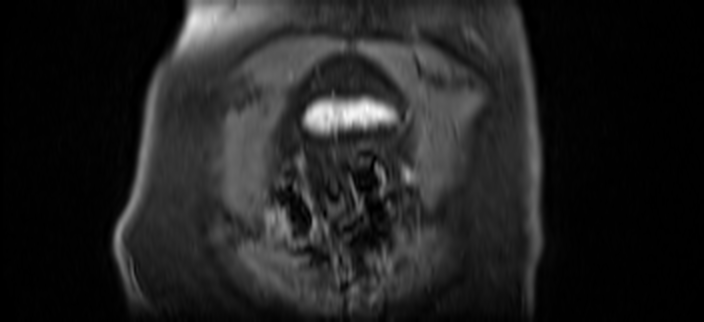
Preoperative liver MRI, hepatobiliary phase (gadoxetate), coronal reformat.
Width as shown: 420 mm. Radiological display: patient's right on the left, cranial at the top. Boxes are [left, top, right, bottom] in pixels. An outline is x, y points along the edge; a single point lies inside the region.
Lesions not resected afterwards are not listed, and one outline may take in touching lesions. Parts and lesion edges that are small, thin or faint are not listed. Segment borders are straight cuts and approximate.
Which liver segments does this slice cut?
Segments 2 and 3.